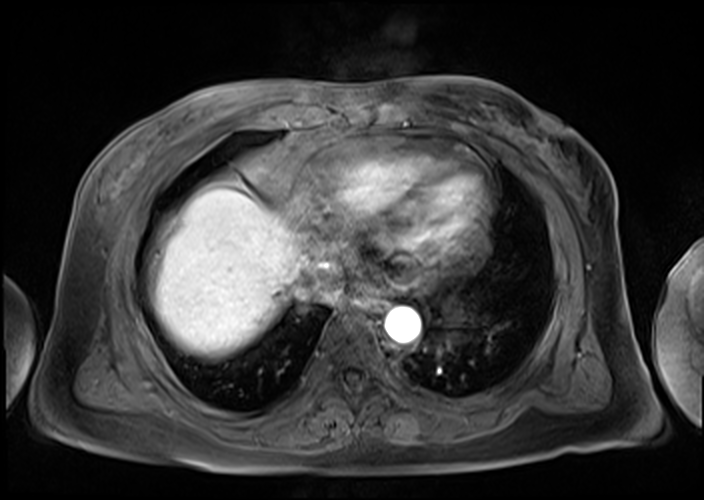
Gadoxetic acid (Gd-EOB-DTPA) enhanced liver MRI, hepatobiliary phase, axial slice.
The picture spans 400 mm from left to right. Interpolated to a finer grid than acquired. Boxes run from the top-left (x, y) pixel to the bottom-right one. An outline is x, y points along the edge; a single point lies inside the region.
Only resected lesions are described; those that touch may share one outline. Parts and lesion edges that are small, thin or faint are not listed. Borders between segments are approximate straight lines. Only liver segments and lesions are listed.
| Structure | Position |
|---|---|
| segment IV | outline 210,190 237,190 266,212 275,214 303,246 305,263 297,275 272,261 267,253 256,249 217,217 212,217 198,203 198,198 |
| segment VII | outline 274,298 287,298 287,301 267,331 251,345 223,357 198,355 186,349 172,337 162,321 162,318 249,306 250,302 261,304 262,300 |
| segment VIII | outline 192,202 243,236 272,262 295,274 285,297 179,317 158,315 156,276 164,246 180,227 |